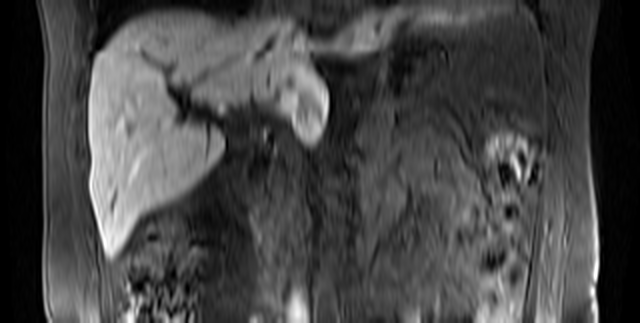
Liver MRI in the hepatobiliary phase after gadoxetic acid, coronal reconstruction from the axial series.
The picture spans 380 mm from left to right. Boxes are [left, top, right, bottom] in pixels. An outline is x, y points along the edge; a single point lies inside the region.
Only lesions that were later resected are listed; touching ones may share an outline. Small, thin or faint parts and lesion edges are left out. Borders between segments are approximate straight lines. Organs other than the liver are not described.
Segment 1: (301, 93). Segment 2 lies at (365, 35). Segment 4 is seen at (278, 51). Segment 5 lies at (139, 160). Segment 8 lies at (177, 58).
No resected lesion lies on this slice.